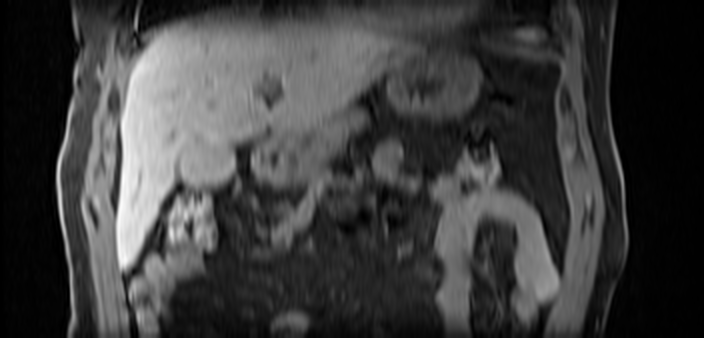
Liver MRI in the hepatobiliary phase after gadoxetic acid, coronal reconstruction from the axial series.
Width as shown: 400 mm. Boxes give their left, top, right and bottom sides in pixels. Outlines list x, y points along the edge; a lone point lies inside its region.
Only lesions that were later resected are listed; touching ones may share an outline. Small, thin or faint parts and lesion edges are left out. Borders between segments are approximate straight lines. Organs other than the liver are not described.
Segment 2 occupies left=286, top=21, right=425, bottom=88. Segment 3 is seen at left=272, top=84, right=361, bottom=126. Segment 4: left=192, top=11, right=287, bottom=142. Segment 5: outline (122, 127) (191, 127) (201, 137) (208, 137) (211, 143) (210, 147) (187, 147) (175, 159) (171, 188) (159, 202) (157, 215) (147, 228) (130, 268) (120, 267) (116, 241) (122, 178). Segment 8 lies at left=122, top=11, right=191, bottom=126.